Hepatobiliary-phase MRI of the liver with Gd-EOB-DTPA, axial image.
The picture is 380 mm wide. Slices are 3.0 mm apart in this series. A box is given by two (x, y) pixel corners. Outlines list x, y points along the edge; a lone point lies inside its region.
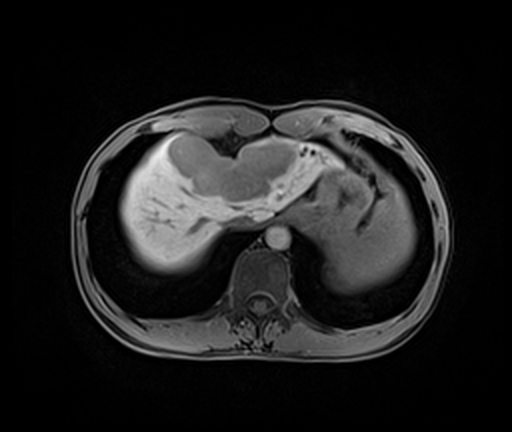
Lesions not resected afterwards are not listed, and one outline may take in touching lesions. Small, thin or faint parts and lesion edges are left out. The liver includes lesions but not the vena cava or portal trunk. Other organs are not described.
The liver occupies outline (180, 134) (199, 138) (218, 156) (227, 156) (230, 160) (235, 160) (244, 146) (277, 138) (319, 146) (339, 165) (324, 169) (305, 191) (263, 221) (242, 213) (240, 207) (237, 215) (219, 224) (219, 229) (193, 263) (162, 269) (148, 263) (138, 253) (124, 223) (122, 202) (132, 174) (162, 144) (173, 142). The spleen lies at outline (392, 194) (397, 194) (403, 200) (405, 211) (413, 222) (413, 249) (407, 261) (397, 271) (371, 285) (342, 287) (336, 281) (336, 264) (340, 254) (364, 235) (378, 202). Focal liver lesion: outline (180, 134) (199, 138) (218, 156) (230, 160) (237, 160) (244, 146) (264, 142) (295, 142) (297, 157) (269, 184) (265, 197) (226, 201) (223, 195) (196, 193) (192, 180) (168, 159) (166, 146), longest diameter 98 mm here, darker than the surrounding parenchyma.